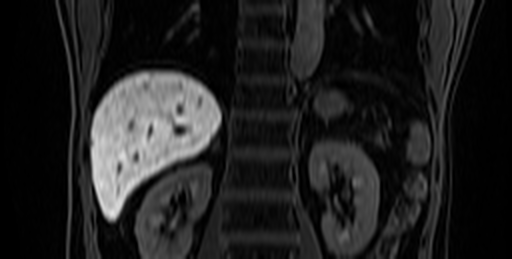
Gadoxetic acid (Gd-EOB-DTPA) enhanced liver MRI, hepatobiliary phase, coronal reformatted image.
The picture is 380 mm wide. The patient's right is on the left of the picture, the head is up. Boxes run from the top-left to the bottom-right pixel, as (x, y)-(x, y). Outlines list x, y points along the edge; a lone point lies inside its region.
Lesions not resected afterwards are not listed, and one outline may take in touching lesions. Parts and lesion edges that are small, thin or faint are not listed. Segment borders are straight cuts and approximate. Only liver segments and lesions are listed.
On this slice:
- S6: outline (94, 121) (219, 121) (219, 124) (198, 153) (194, 153) (192, 157) (183, 157) (180, 161) (173, 161) (139, 181) (129, 191) (117, 217) (107, 218) (98, 201) (92, 176)
- S7: outline (131, 73) (182, 73) (185, 77) (198, 81) (215, 98) (221, 114) (219, 120) (94, 120) (96, 110) (106, 94)